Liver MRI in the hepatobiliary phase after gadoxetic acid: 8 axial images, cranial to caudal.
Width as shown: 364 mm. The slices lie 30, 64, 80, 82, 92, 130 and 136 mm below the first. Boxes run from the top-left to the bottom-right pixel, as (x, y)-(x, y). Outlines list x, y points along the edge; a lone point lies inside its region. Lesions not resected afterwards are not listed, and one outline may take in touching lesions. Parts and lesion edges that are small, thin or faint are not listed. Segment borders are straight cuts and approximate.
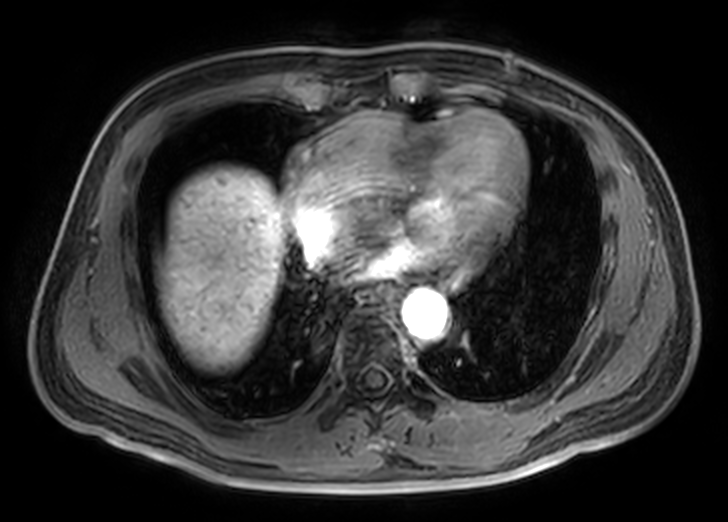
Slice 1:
Shows segments IV, VII and VIII.
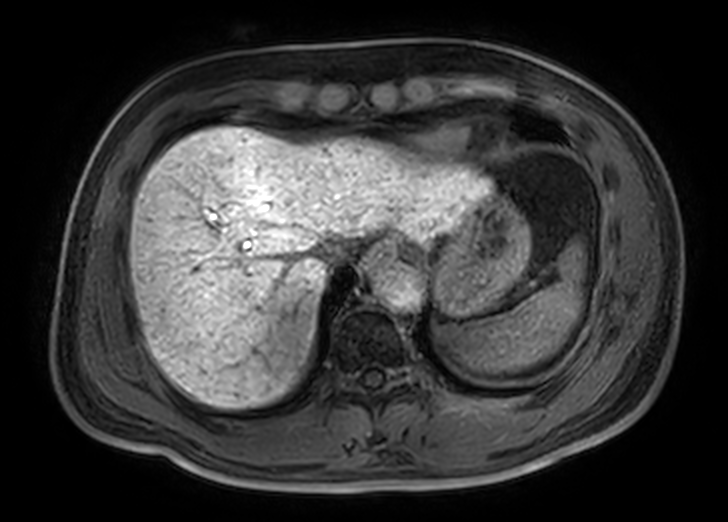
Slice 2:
Shows segments II, IV, VII and VIII.
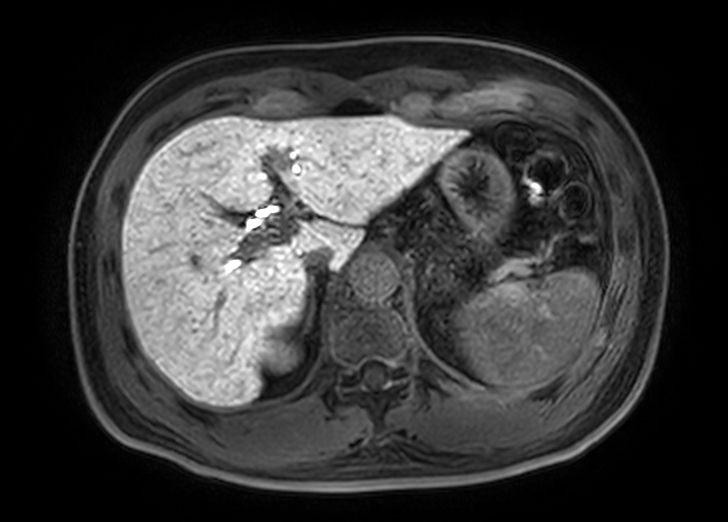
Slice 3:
Shows segments I, III, IV, V and VI.
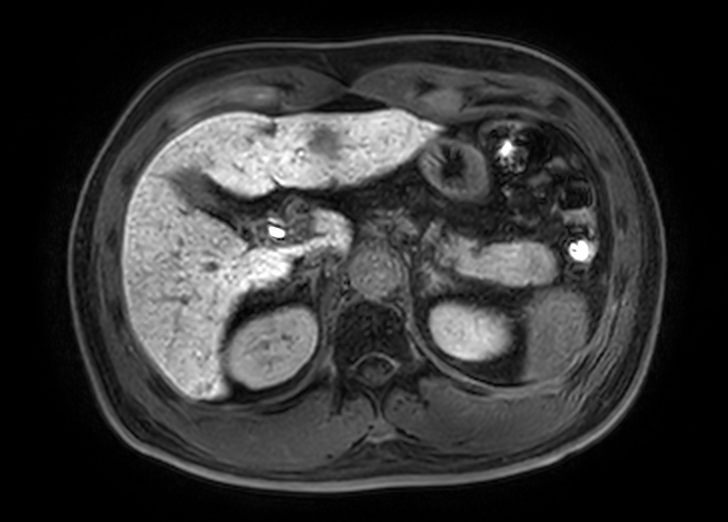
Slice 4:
Shows segments I, III, IV, V and VI. Lesion 1 at (308, 126)-(343, 159), lying in segment III, measuring 20 mm on this slice, hypointense to the surrounding liver. Lesion 2 at (328, 176)-(337, 185), lying in segment III, 6 mm across on this slice, hypointense relative to the liver.
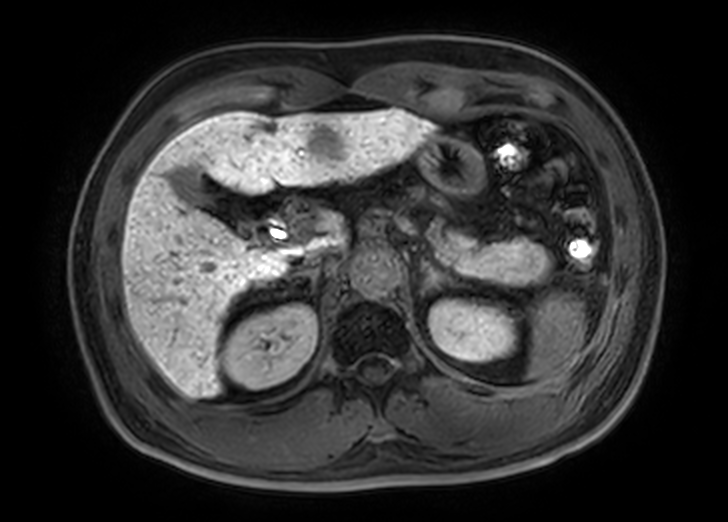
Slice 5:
Shows segments I, III, IV, V and VI. Lesion 1 at (308, 124)-(347, 163), in segment III, measuring 23 mm on this slice, darker than the surrounding parenchyma.
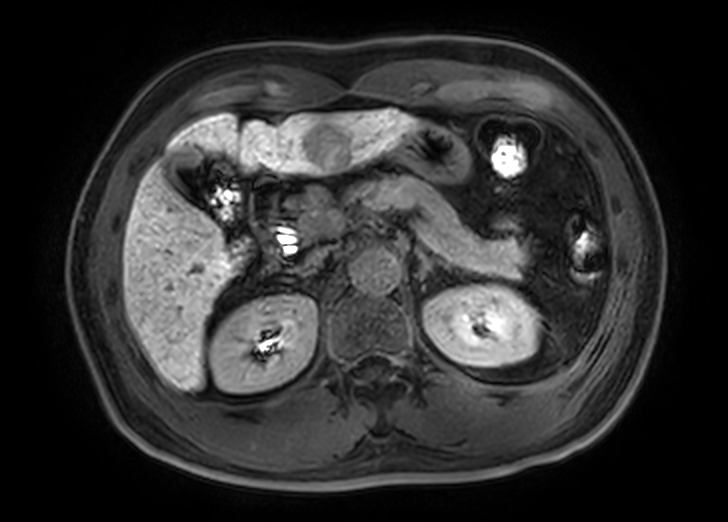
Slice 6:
Shows segments III, IV, V and VI. Lesion 1 at (302, 124)-(353, 173), lying in segment III, longest diameter 28 mm here, hypointense relative to the liver.
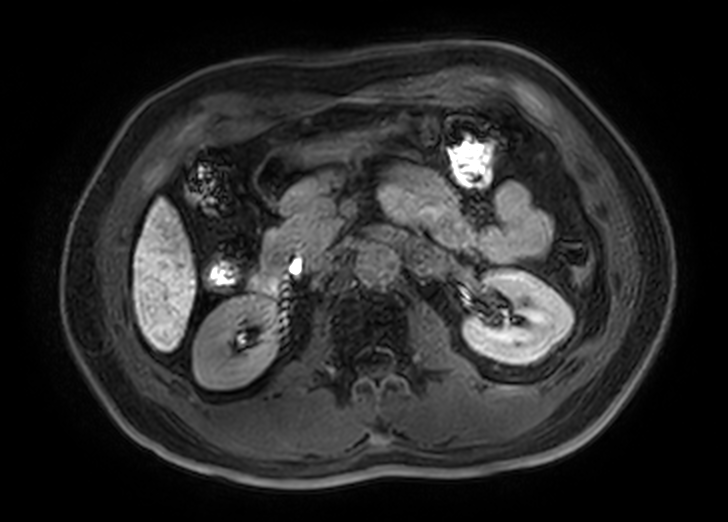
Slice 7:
Shows the liver.
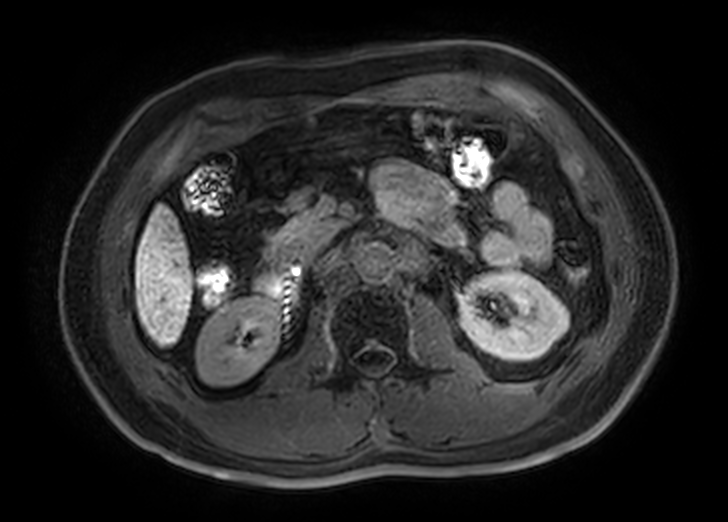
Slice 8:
Shows the liver.
Impression: lesion 1 in segment III, up to 28 mm across; lesion 2 in segment III, up to 6 mm across; later resected.